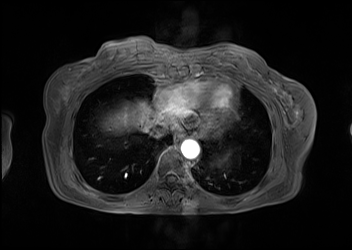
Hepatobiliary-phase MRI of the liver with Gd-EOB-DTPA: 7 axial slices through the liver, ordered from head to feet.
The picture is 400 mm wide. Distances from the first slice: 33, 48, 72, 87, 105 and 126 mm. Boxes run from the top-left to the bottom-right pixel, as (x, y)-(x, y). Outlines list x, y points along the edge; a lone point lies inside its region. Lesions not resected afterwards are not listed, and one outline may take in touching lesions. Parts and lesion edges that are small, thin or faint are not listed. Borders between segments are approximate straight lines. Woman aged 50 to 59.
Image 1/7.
Seen here: segments IV and VIII.
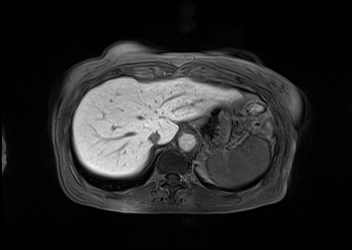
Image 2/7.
Seen here: segments I, II, IV, VII and VIII.
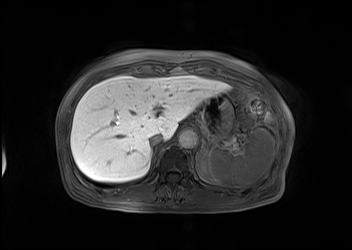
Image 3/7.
Seen here: segments I, II, IV, VII and VIII.
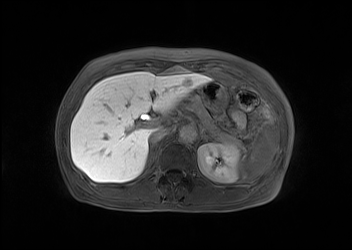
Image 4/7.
Seen here: segments III, IV, V and VI.
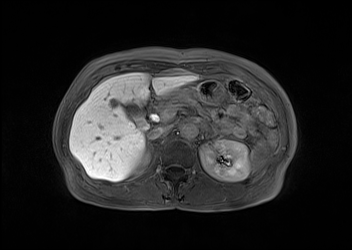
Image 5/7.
Seen here: segments III, IV, V and VI. Lesion at (108, 97)-(119, 108), in segment V, longest diameter 14 mm here, hypointense relative to the liver.
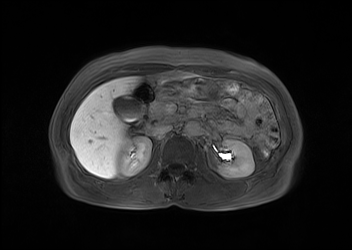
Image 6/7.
Seen here: segments IV, V and VI.
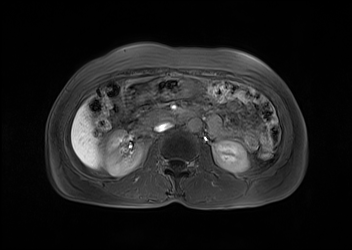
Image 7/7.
Seen here: the liver.
Impression: lesion in segment V, up to 14 mm across; later resected. Pathology result on record: hepatic metastasis.